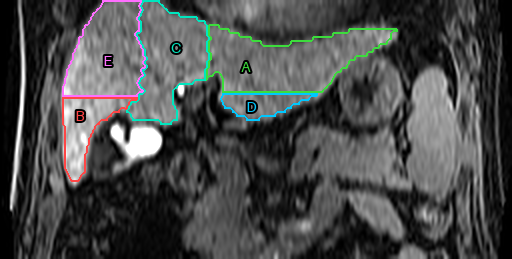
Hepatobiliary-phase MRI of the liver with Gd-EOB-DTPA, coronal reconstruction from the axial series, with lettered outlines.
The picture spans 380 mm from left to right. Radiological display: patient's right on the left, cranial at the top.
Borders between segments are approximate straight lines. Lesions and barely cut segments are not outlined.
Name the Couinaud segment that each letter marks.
A: segment II
B: segment V
C: segment IV
D: segment III
E: segment VIII